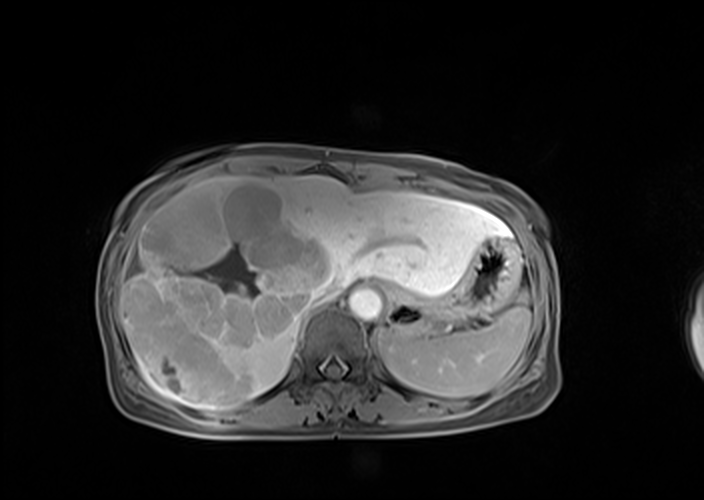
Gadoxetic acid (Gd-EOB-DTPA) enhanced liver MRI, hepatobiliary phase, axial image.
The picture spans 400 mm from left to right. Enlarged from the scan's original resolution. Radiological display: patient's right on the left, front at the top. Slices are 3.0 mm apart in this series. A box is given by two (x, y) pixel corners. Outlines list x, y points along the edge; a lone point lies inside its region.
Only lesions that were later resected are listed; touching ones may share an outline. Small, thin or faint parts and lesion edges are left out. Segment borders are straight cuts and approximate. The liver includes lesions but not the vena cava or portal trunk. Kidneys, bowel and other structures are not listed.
Anatomy and findings:
- Liver: (120, 176)-(513, 409)
- Spleen: (382, 308)-(529, 393)
- Focal liver lesion: (120, 176)-(333, 409); in segments VII and VIII; 135 mm across on this slice